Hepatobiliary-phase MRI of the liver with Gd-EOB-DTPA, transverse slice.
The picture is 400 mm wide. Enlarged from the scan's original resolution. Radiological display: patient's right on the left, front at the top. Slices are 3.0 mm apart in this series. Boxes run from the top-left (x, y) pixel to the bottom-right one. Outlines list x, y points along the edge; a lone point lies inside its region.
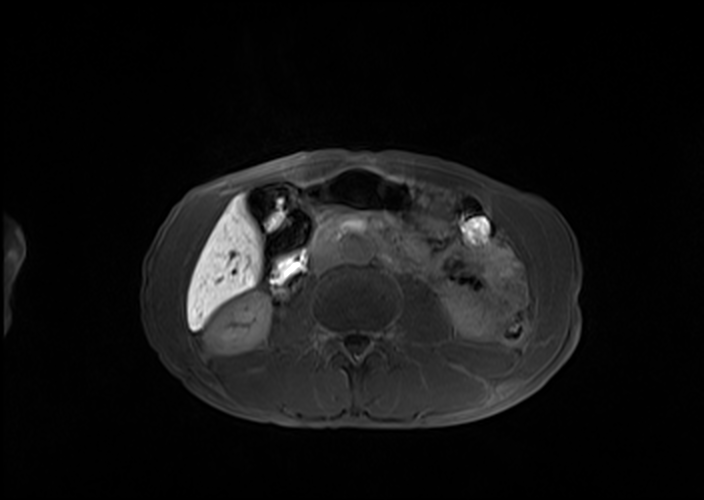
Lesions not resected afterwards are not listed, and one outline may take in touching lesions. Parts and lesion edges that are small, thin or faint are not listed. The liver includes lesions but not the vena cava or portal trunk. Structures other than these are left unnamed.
Anatomy and findings:
- Liver: (188, 194) to (261, 329)
- Right back muscle group (paraspinal): (298, 389)
- Left back muscle group (paraspinal): (362, 362) to (481, 415)
This slice passes through no resected lesion.